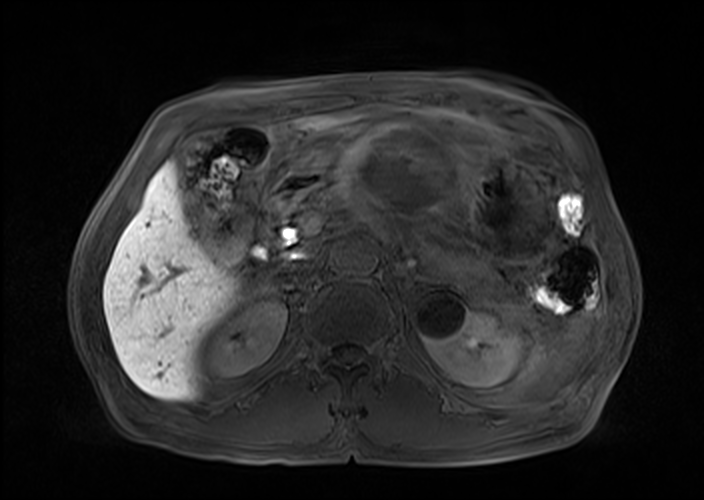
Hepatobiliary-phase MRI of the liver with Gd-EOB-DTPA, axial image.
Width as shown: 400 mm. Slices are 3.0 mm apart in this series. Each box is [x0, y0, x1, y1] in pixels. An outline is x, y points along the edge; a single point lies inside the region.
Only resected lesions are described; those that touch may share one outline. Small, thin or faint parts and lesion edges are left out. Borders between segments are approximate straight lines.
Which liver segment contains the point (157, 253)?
Segment 5.
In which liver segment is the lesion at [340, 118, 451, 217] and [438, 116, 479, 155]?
Segment 3.
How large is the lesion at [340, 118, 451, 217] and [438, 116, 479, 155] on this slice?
About 66 mm (largest piece).
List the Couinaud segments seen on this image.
Segments 3, 4, 5 and 6.